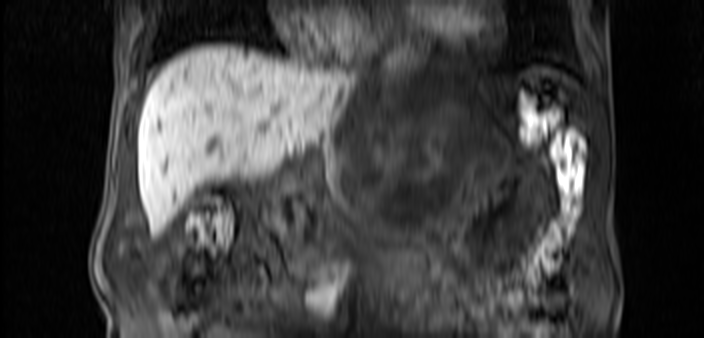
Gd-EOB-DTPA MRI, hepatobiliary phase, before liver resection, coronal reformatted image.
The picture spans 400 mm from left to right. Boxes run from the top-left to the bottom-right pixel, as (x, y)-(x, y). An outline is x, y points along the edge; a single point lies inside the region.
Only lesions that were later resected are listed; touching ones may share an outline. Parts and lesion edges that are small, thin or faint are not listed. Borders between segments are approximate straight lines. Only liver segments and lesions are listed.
Segment 2 is seen at outline (320, 74) (458, 74) (465, 85) (477, 91) (483, 109) (501, 117) (501, 120) (489, 120) (487, 125) (495, 137) (507, 138) (505, 146) (511, 157) (321, 158) (320, 149) (312, 146) (320, 104). Segment 3 occupies outline (323, 158) (508, 158) (509, 162) (497, 170) (499, 178) (492, 184) (477, 184) (464, 200) (451, 200) (443, 215) (434, 216) (422, 231) (381, 231) (370, 221) (339, 210) (328, 199) (332, 191) (326, 188). Segment 4 lies at outline (224, 48) (241, 48) (243, 53) (276, 58) (279, 63) (296, 63) (307, 74) (319, 74) (311, 146) (291, 147) (272, 173) (265, 173) (262, 179) (244, 179) (242, 184) (210, 183) (218, 167) (218, 117) (226, 83). Segment 5 occupies outline (138, 169) (213, 169) (213, 172) (209, 183) (199, 186) (179, 215) (167, 223) (163, 236) (153, 242) (148, 236) (148, 217) (140, 204). Segment 8 lies at outline (197, 42) (241, 43) (241, 47) (223, 48) (225, 83) (219, 96) (217, 167) (138, 168) (136, 138) (140, 107) (144, 104) (150, 80) (156, 77) (160, 64) (167, 58) (184, 53) (186, 48) (194, 48). The hepatic lesion is seen at outline (357, 74) (458, 74) (483, 109) (501, 117) (485, 125) (507, 138) (509, 151) (497, 154) (503, 162) (491, 165) (482, 184) (449, 200) (422, 231) (381, 231) (368, 210) (343, 210) (332, 188) (340, 170) (328, 167) (326, 138), located in segments 2 and 3, 104 mm across on this slice, hypointense to the surrounding liver.